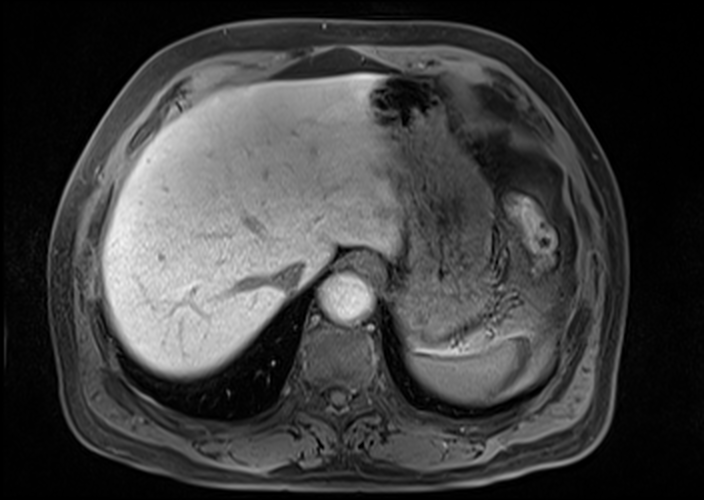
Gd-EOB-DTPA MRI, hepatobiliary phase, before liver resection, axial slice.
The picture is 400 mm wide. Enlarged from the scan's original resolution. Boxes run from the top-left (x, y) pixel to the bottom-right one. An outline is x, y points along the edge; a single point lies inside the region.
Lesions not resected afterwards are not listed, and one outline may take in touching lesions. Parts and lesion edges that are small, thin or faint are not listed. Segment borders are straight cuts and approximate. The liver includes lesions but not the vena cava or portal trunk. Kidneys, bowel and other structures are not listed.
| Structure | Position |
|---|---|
| liver | outline 350,74 377,78 367,101 387,148 385,175 397,206 395,249 334,243 329,261 301,289 298,280 304,266 297,261 265,279 252,279 279,290 281,303 235,353 207,371 172,375 144,363 114,323 104,279 104,250 120,194 146,148 168,124 216,92 |
| spleen | outline 506,346 515,346 517,350 515,369 477,397 458,397 457,393 436,389 414,369 420,358 430,362 475,360 495,354 |